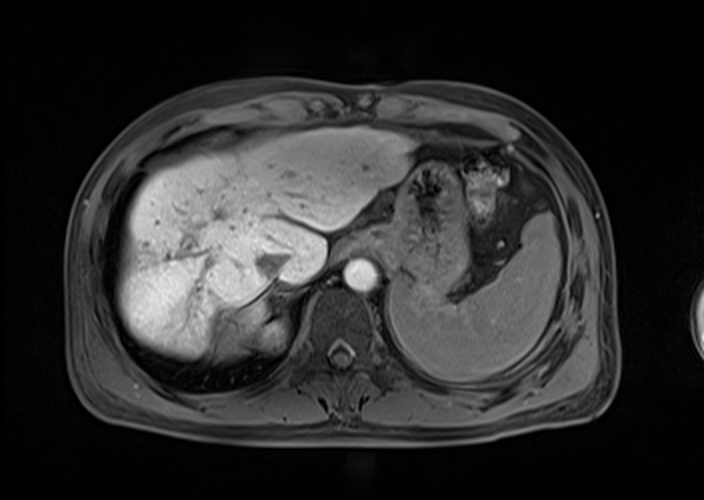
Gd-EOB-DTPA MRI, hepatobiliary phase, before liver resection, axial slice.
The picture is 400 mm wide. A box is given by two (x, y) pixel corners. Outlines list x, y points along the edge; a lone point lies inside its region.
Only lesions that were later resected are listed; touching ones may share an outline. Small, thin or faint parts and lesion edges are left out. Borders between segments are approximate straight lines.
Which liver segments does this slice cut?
Couinaud segments I, II, IV, VII and VIII.
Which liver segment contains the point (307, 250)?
Couinaud segment I.
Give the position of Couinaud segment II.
Outline (348, 126) (369, 126) (405, 134) (415, 148) (411, 167) (399, 183) (378, 187) (375, 195) (349, 223) (333, 231) (316, 231) (307, 223) (288, 217) (284, 205) (280, 134).
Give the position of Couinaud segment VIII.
Outline (160, 172) (167, 172) (277, 242) (275, 253) (264, 253) (259, 258) (261, 271) (162, 273) (128, 279) (130, 210) (138, 194).